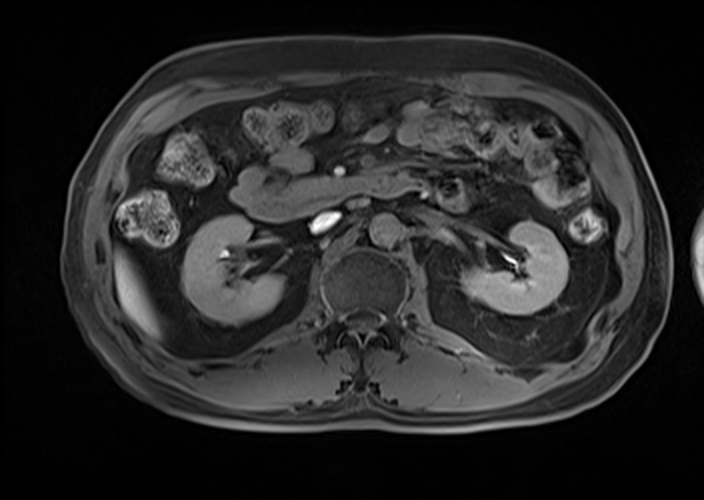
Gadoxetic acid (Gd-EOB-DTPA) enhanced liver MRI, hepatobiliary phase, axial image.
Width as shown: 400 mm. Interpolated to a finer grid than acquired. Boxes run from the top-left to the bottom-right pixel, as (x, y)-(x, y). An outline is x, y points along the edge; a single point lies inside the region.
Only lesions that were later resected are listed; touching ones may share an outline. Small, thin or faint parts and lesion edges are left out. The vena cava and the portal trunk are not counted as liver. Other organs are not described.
The liver is seen at outline (114, 248) (121, 248) (135, 264) (137, 277) (155, 310) (161, 337) (150, 337) (122, 309) (114, 279). The right paraspinal muscle group occupies (202, 340)-(353, 405). The left paraspinal muscle group is seen at (368, 342)-(525, 409).